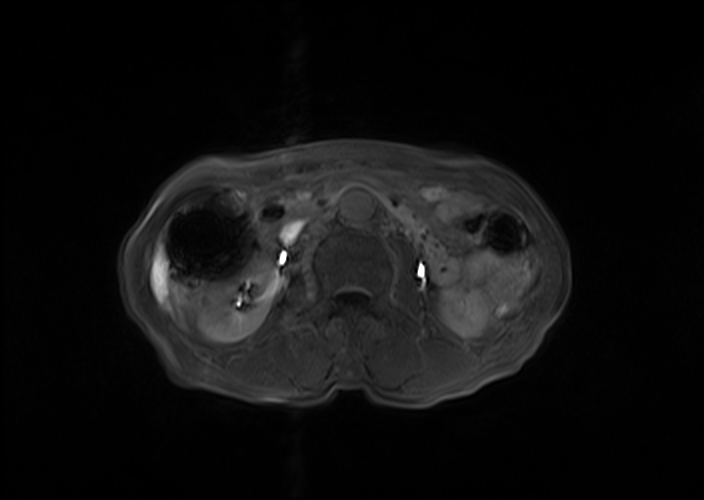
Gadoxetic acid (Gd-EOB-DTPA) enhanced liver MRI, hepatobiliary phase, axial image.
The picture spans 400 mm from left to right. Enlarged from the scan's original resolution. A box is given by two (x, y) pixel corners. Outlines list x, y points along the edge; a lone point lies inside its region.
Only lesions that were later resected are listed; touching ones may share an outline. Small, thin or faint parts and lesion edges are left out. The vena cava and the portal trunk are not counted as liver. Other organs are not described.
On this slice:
- Liver: outline (160, 244) (161, 249) (163, 250) (165, 267) (167, 268) (167, 275) (165, 276) (165, 279) (167, 280) (167, 299) (169, 300) (169, 309) (160, 303) (160, 300) (156, 297) (156, 294) (152, 289) (152, 282) (150, 281) (150, 264) (152, 263) (152, 256)
- Right paraspinal musculature: (303, 361)
- Left paraspinal musculature: outline (394, 322) (415, 324) (427, 332) (428, 340) (469, 352) (475, 358) (473, 365) (459, 377) (427, 389) (406, 391) (401, 385) (382, 383) (368, 367) (362, 334) (368, 326) (381, 324) (391, 336)